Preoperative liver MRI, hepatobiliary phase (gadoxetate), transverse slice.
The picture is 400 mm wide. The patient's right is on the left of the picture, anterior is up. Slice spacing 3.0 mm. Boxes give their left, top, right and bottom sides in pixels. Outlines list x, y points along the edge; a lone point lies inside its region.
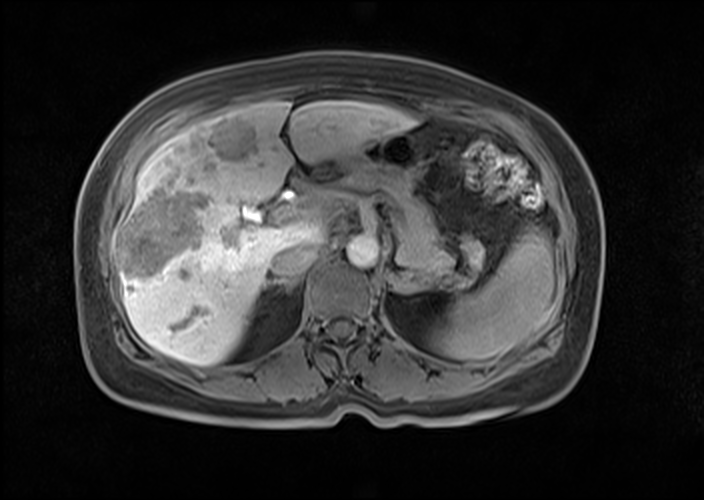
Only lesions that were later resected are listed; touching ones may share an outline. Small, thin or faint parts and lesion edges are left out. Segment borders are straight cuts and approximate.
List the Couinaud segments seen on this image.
Couinaud segments I, III, IV, V and VI.
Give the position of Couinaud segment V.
Outline (188, 128) (201, 134) (245, 194) (245, 199) (237, 202) (237, 217) (246, 224) (279, 232) (283, 249) (267, 266) (265, 279) (120, 289) (114, 273) (114, 228) (136, 193) (136, 174) (156, 150).
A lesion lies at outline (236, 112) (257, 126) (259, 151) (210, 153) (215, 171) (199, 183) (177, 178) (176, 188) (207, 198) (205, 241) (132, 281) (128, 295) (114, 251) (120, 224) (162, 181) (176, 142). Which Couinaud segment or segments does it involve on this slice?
Couinaud segment V, partly also Couinaud segment IV.
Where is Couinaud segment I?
Outline (308, 216) (319, 218) (327, 228) (327, 235) (317, 243) (302, 243) (301, 245) (292, 245) (291, 249) (284, 249) (284, 242) (280, 232).
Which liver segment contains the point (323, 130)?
Couinaud segment III.
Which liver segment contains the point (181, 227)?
Couinaud segment V.